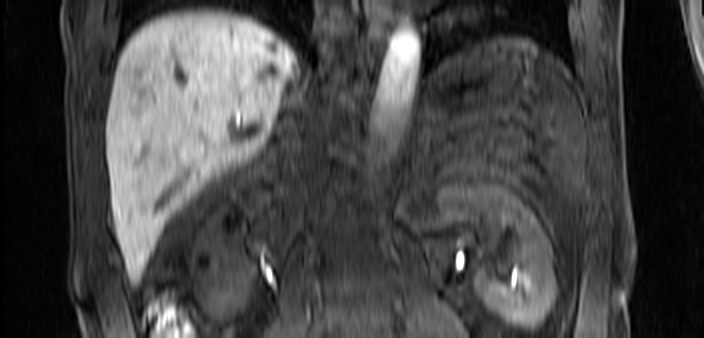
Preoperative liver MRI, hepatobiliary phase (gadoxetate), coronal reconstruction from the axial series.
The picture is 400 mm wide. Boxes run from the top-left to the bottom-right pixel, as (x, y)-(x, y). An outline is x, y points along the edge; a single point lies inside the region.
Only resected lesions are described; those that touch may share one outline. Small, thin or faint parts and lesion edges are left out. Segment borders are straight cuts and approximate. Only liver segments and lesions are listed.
Couinaud segment V lies at outline (108, 121) (253, 121) (247, 133) (251, 157) (204, 179) (195, 194) (169, 212) (138, 279) (131, 279) (128, 273) (114, 215) (106, 146). Couinaud segment VI is seen at outline (254, 121) (270, 121) (271, 125) (261, 146) (255, 149) (252, 157) (252, 138) (248, 133) (252, 130). Couinaud segment VII is seen at outline (261, 26) (277, 42) (285, 43) (293, 59) (293, 77) (285, 80) (277, 114) (272, 121) (254, 120) (256, 112) (268, 104) (264, 75) (258, 61) (260, 54) (256, 51) (256, 33). Couinaud segment VIII is seen at outline (191, 5) (206, 5) (209, 11) (235, 11) (259, 27) (255, 51) (267, 104) (255, 112) (253, 120) (108, 120) (116, 70) (130, 38) (147, 21) (164, 16) (166, 11) (188, 11).